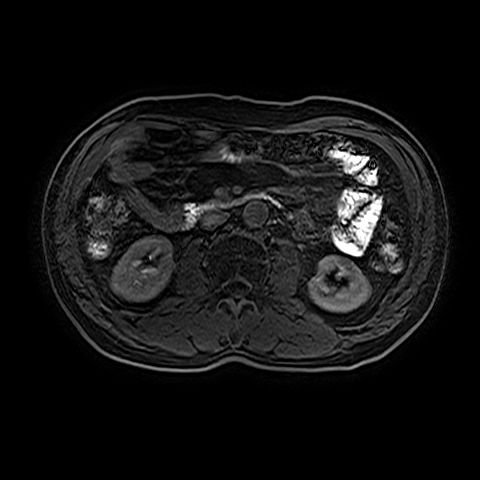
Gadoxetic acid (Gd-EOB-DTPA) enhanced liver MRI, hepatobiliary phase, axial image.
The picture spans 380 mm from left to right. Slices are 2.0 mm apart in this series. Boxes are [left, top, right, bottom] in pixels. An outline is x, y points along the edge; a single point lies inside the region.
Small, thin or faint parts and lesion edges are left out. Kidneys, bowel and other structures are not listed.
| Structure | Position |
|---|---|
| right paraspinal muscle group | [136, 304, 229, 354] |
| left paraspinal muscle group | [244, 310, 339, 357] |